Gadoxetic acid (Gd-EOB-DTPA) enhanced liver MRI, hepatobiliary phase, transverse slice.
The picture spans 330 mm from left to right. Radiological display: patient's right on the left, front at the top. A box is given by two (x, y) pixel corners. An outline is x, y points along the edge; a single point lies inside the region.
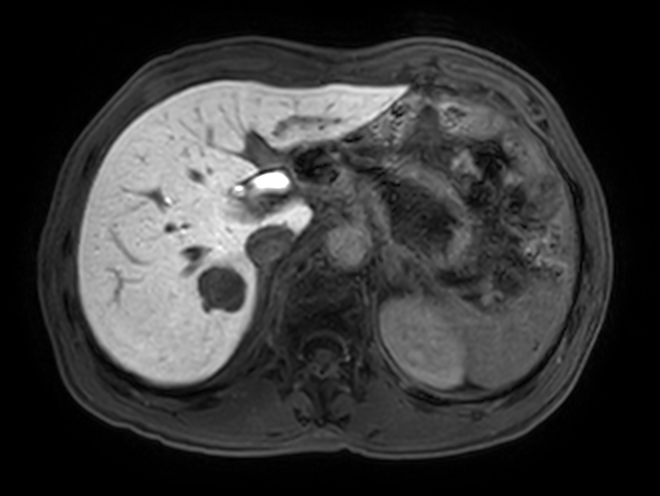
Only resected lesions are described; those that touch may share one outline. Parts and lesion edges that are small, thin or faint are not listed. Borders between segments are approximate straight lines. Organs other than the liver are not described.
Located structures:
- Couinaud segment I: (296, 215)
- Couinaud segment III: (286, 116)
- Couinaud segment IV: (205, 127)
- Couinaud segment VII: (175, 319)
- Couinaud segment VIII: (144, 203)
- Lesion: (196, 266)-(247, 313); lying in Couinaud segment VII; 28 mm across on this slice; hypointense relative to the liver